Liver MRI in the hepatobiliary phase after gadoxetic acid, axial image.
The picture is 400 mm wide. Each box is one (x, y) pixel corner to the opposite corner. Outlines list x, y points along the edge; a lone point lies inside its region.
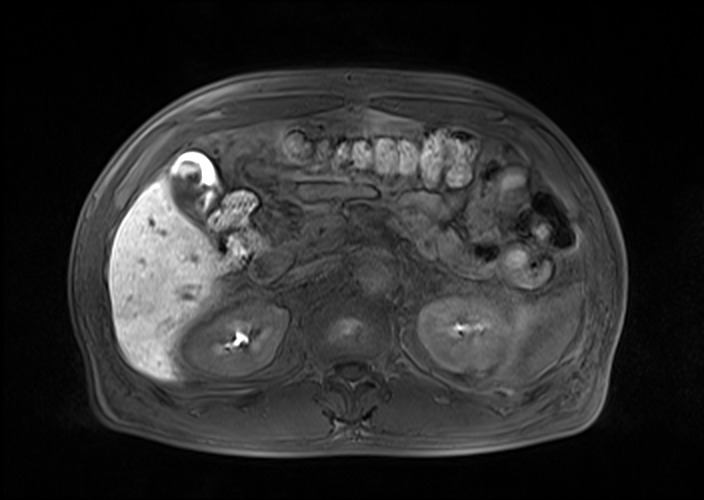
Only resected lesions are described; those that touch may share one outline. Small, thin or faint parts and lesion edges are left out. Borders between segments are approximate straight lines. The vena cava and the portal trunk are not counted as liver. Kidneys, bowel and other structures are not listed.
{"liver": "outline 156,182 167,184 175,209 205,236 219,262 219,277 213,293 175,342 175,371 171,379 154,377 128,361 116,335 108,283 116,232 140,194", "spleen": "outline 566,292 577,294 573,333 569,334 567,345 561,350 557,363 552,363 549,369 536,373 535,377 526,379 520,373 520,362 522,356 526,355 528,342 542,329 552,302", "right paraspinal musculature": "outline 280,394 289,396 294,402 313,398 318,404 322,403 324,394 337,394 345,402 345,417 334,421 333,427 313,439 232,439 210,429 202,421 214,412 243,410 257,404 262,396", "left paraspinal musculature": "(414, 410)"}
This slice passes through no resected lesion.